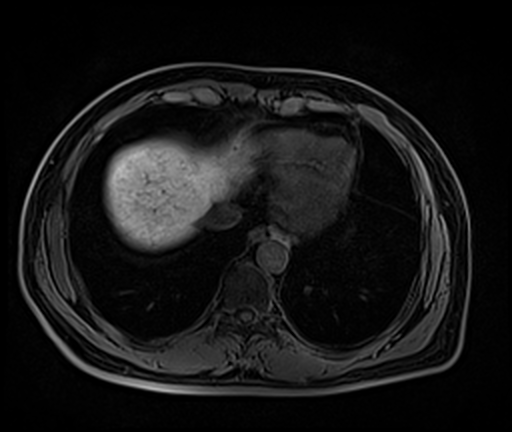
Gadoxetic acid (Gd-EOB-DTPA) enhanced liver MRI, hepatobiliary phase, axial slice.
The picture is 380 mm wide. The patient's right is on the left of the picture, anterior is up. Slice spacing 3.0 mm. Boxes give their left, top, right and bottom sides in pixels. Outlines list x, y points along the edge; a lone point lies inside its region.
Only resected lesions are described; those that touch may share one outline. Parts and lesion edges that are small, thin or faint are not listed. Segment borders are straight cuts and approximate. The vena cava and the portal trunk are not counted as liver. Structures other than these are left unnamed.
Anatomy and findings:
- Liver: left=108, top=142, right=249, bottom=247